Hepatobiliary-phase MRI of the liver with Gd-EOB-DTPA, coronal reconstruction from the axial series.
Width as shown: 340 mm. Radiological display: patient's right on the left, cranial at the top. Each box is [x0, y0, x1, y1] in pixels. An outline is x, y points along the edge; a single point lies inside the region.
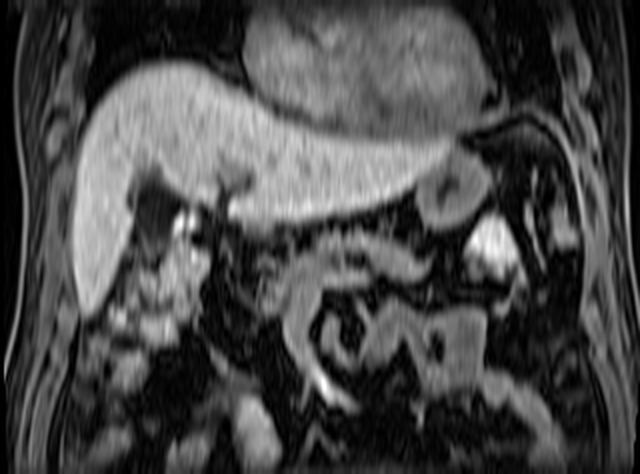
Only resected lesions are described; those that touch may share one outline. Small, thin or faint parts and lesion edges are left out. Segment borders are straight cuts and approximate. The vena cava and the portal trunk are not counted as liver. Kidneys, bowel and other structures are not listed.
Liver: outline 177,59 305,132 361,145 448,138 449,149 428,177 374,210 331,210 278,229 228,222 226,199 248,191 248,177 217,177 216,203 183,196 164,177 131,177 125,248 101,307 89,315 74,274 76,153 115,86 143,66 174,66.
No resected lesion lies on this slice.